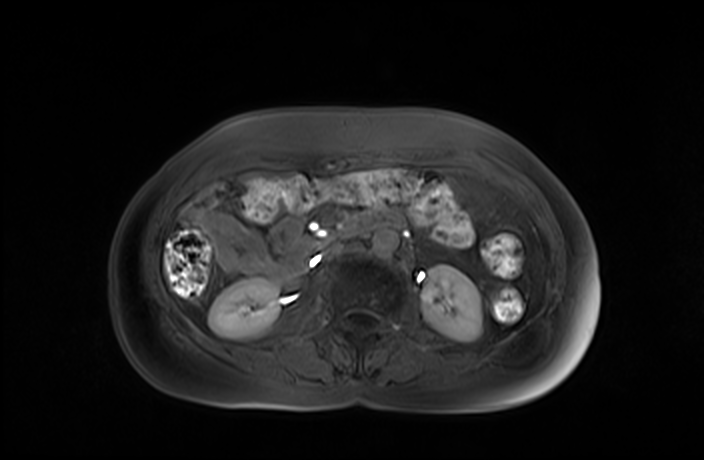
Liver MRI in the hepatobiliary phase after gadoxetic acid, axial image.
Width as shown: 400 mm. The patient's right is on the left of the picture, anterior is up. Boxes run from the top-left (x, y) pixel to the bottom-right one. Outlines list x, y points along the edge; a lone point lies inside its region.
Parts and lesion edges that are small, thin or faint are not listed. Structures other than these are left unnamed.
Findings:
- Right paraspinal muscle group (erector spinae): (301, 356)
- Left paraspinal muscle group (erector spinae): (411, 359)